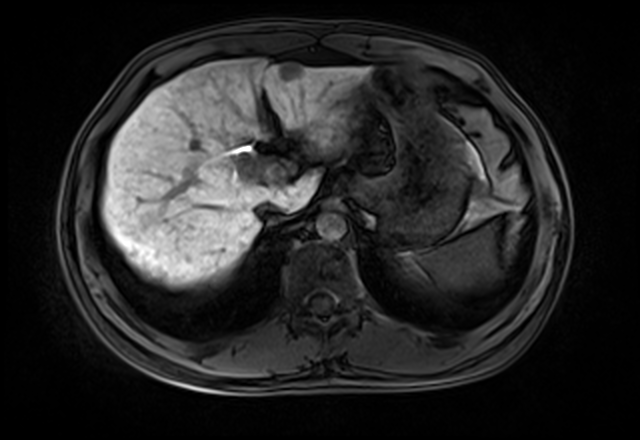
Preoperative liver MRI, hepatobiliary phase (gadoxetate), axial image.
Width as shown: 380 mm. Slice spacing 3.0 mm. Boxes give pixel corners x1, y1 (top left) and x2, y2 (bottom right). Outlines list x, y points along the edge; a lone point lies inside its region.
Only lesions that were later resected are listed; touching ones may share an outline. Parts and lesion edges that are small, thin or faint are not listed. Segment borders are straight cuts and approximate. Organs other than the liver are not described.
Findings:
- Segment 1: outline 306,174 313,174 317,178 317,187 311,199 301,209 286,211 275,203 262,199 262,188 283,188
- Segment 3: outline 284,62 295,62 306,68 367,68 365,77 343,100 345,127 343,137 335,147 324,149 303,129 286,127 272,107 266,91 266,72 268,66
- Segment 4: outline 240,58 263,58 267,62 265,87 255,96 261,133 259,137 242,137 230,143 178,76 210,62
- Segment 7: outline 108,184 169,194 196,204 253,206 259,229 223,275 187,285 168,285 140,271 110,233 104,219 104,192
- Segment 8: outline 174,78 185,84 205,115 227,138 231,144 229,159 239,181 261,188 259,203 210,205 169,193 108,183 108,158 116,134 156,88
- Lesion: outline 284,62 295,62 296,64 301,64 303,66 303,75 299,79 284,81 278,75 278,66; in segment 3; 16 mm across on this slice; hypointense relative to the liver